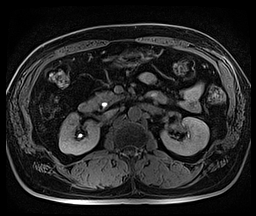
Gd-EOB-DTPA MRI, hepatobiliary phase, before liver resection, transverse slice.
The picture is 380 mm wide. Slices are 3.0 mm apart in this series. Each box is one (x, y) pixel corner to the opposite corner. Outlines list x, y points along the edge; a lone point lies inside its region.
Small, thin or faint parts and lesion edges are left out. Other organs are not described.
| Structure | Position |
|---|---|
| right paraspinal muscle group (erector spinae) | (71, 158) to (127, 187) |
| left paraspinal muscle group (erector spinae) | (134, 160) to (189, 188) |